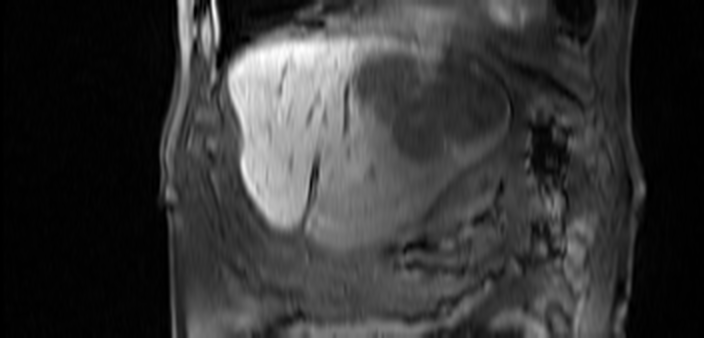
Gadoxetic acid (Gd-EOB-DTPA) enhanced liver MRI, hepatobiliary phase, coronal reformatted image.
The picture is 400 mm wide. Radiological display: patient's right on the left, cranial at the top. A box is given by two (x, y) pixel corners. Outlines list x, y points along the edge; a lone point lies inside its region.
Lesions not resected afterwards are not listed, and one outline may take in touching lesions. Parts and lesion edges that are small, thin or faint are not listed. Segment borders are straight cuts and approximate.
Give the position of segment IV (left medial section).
Outline (273, 37) (286, 37) (289, 42) (300, 42) (303, 37) (347, 37) (343, 104) (325, 151) (313, 159) (309, 210) (294, 231) (275, 231) (269, 226) (244, 188) (244, 128) (232, 93) (234, 64) (250, 48) (260, 48).
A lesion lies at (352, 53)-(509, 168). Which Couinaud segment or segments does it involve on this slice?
Segment II with extension into segment III.
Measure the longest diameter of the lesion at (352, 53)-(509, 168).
About 91 mm.
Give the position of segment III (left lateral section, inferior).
(304, 116)-(513, 252).
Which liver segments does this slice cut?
Segments II, III and IV.
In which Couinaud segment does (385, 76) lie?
Segment II (left lateral section, superior).
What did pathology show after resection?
Hepatocellular carcinoma.